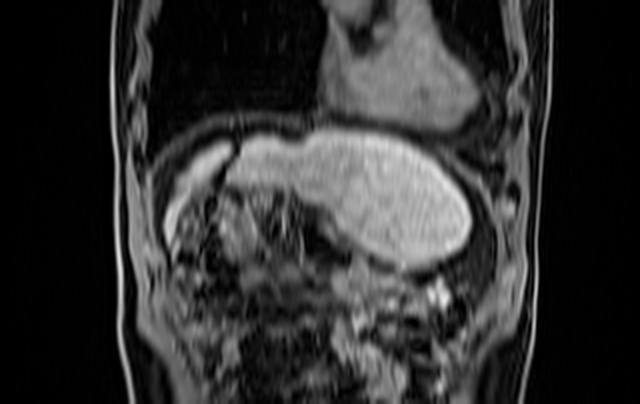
Preoperative liver MRI, hepatobiliary phase (gadoxetate), coronal reformatted image.
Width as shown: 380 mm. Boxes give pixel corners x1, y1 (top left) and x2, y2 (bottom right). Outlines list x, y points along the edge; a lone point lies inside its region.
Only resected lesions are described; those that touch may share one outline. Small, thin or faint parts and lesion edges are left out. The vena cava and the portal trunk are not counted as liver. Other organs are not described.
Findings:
- Liver: outline 217,141 228,141 230,146 234,146 233,155 215,167 211,178 212,186 187,188 187,200 183,203 175,223 175,236 169,246 166,246 166,208 170,198 176,195 182,173 186,167 192,165 196,157 200,157 202,152 208,152 and outline 313,131 394,131 417,152 429,152 437,165 452,172 465,188 473,208 469,241 436,267 410,267 408,272 397,272 391,262 373,262 368,251 350,246 326,211 299,201 284,186 274,181 226,185 224,173 232,170 238,152 251,136 274,136 280,146 303,146
- Focal liver lesion: outline 346,157 363,157 365,165 363,167 363,170 360,176 343,176 342,175 344,170 344,162 346,160; 16 mm across on this slice